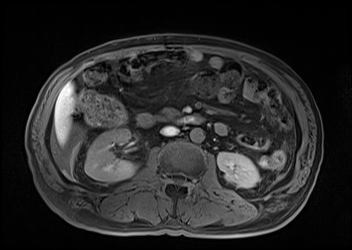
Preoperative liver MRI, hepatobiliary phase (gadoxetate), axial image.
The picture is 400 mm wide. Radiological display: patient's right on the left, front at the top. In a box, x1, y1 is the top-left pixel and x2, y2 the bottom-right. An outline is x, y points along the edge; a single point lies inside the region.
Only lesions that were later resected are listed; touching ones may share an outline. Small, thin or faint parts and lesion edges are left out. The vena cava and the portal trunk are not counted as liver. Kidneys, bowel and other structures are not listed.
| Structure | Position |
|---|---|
| liver | outline 67,84 71,86 72,109 68,116 66,136 63,142 60,142 55,124 55,107 61,91 |
| right paraspinal musculature | outline 143,192 161,193 169,200 168,212 162,218 159,218 155,223 138,218 135,215 132,217 130,222 123,223 105,217 99,209 100,204 105,199 125,195 126,193 136,194 |
| left paraspinal musculature | outline 184,198 190,198 192,201 206,198 208,201 216,203 246,203 252,205 254,214 237,224 224,226 220,220 216,220 200,226 190,226 181,221 177,214 177,203 |
No resected lesion lies on this slice.